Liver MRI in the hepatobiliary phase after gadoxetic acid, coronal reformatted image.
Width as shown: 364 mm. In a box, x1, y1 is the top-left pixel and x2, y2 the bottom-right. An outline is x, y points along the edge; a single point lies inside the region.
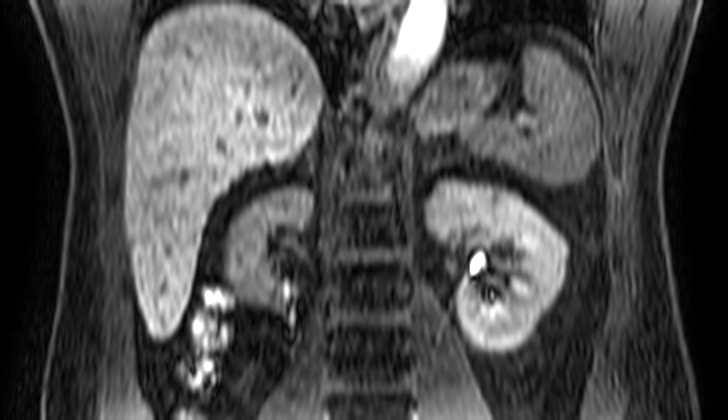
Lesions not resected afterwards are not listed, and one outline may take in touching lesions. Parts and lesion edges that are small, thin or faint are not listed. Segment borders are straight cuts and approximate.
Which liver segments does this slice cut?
Segments VI and VII.
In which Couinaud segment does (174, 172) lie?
Segment VI.
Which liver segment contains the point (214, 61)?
Segment VII.